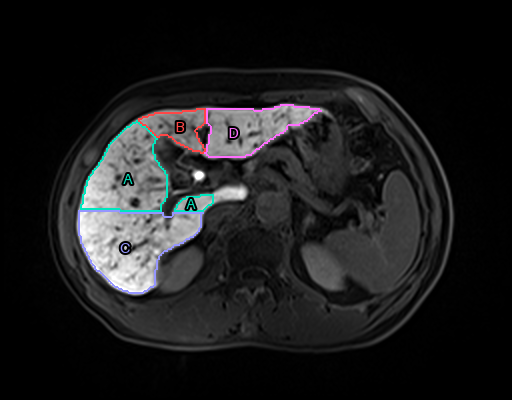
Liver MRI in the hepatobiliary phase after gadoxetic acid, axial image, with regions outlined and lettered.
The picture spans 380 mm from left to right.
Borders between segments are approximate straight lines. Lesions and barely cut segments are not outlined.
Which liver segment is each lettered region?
A: S5
B: S4
C: S6
D: S3